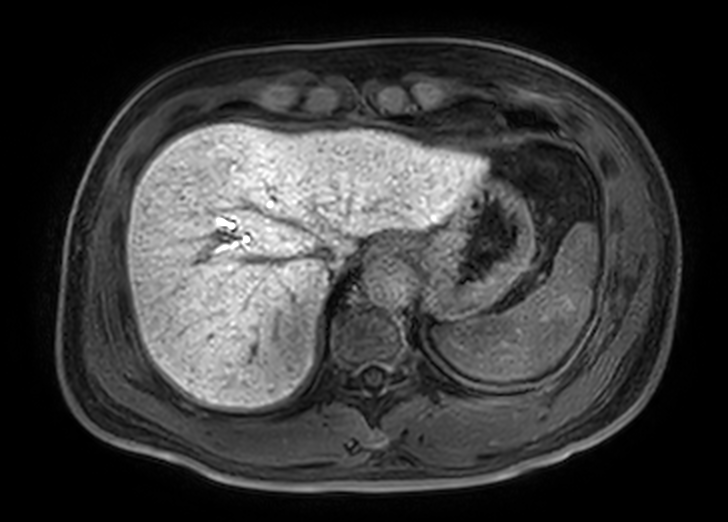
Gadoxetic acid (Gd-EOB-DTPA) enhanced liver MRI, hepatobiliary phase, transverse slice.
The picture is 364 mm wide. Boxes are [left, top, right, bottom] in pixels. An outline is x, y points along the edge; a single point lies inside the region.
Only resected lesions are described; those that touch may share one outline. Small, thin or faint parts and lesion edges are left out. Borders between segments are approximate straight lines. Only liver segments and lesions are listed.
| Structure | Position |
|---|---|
| segment 1 | [326, 234, 355, 257] |
| segment 2 | [286, 130, 483, 237] |
| segment 4 | outline 218,124 241,124 285,134 317,235 166,151 180,138 |
| segment 7 | [130, 254, 327, 407] |
| segment 8 | outline 164,152 317,236 313,247 309,253 130,273 128,228 134,194 152,162 |
No lesion that was later resected is cut by this slice.